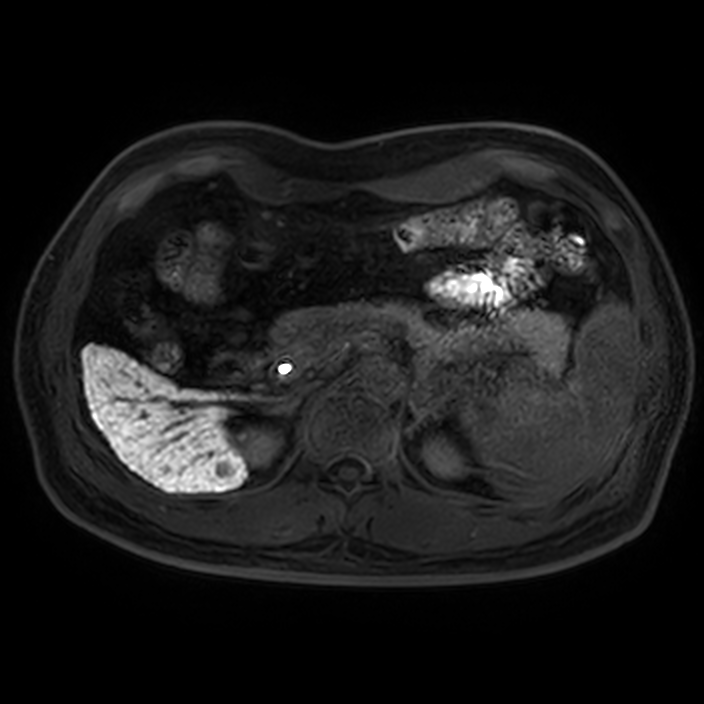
Preoperative liver MRI, hepatobiliary phase (gadoxetate), axial image.
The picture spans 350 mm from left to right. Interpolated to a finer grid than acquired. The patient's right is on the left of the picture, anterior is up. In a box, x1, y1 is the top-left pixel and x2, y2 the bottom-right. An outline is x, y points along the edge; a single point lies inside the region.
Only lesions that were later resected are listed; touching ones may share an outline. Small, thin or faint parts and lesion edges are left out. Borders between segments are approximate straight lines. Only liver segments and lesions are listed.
{"segment 5": "outline 88,346 119,352 164,378 209,392 221,406 221,429 124,461 88,403 82,365 82,352", "segment 6": "outline 220,430 247,468 243,479 231,489 203,493 166,491 152,485 126,463"}